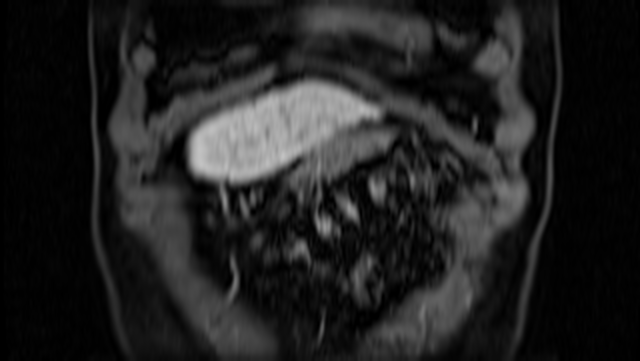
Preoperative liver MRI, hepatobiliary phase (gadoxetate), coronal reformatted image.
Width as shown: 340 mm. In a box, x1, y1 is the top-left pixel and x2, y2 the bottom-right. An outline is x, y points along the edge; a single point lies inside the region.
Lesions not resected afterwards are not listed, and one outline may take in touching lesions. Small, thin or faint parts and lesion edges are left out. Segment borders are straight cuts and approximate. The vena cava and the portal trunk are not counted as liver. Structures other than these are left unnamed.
Liver: outline 305,79 320,79 323,85 348,90 375,108 373,117 347,123 320,146 301,151 290,163 257,174 255,179 230,179 228,174 208,179 196,173 190,162 190,136 205,118 258,102 271,90 290,90.